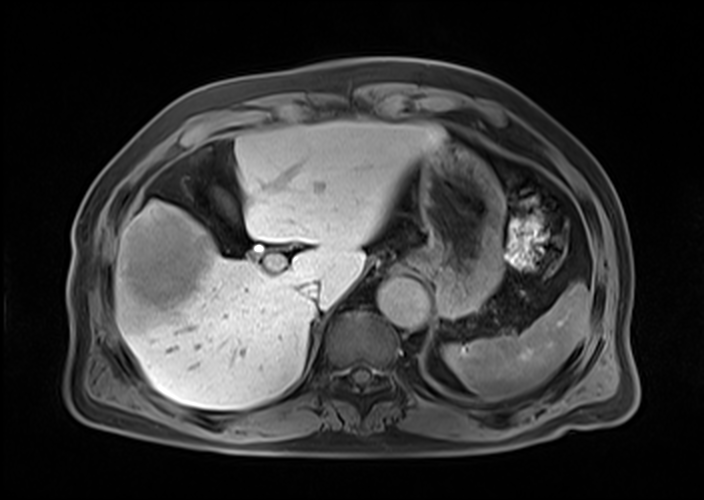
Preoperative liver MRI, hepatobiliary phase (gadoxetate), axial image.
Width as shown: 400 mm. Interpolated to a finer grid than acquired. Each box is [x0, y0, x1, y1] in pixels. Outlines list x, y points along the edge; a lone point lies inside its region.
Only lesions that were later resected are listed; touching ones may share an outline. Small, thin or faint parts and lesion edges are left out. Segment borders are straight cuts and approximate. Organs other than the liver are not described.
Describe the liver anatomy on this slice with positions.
Segment I (caudate lobe) occupies outline 316,246 353,246 365,254 355,281 325,309 320,307 320,282 317,279 300,285 284,273 292,265 294,256. Segment III (left lateral section, inferior) lies at outline 342,120 437,122 445,130 445,139 403,170 379,229 365,243 314,245 250,237 244,229 246,190 238,179 234,138 280,126. Segment V (right anterior section, inferior) is seen at outline 150,200 165,202 199,224 222,258 253,262 270,276 283,270 294,284 299,284 307,301 136,355 114,323 114,254 120,232 150,205. Segment VI (right posterior section, inferior) lies at outline 304,302 313,304 315,315 309,320 303,369 297,381 265,405 255,409 190,407 160,395 144,379 142,366 136,359 140,354 251,322 264,314. Liver lesion: outline 150,210 181,214 209,240 209,259 199,287 181,305 163,311 142,309 128,301 118,281 114,259 120,232, in segment V, 59 mm across on this slice, hypointense relative to the liver.